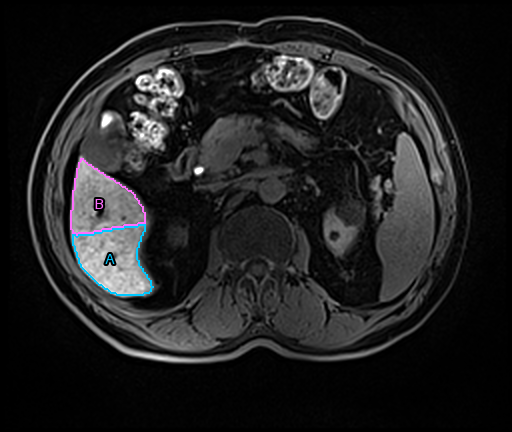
Hepatobiliary-phase MRI of the liver with Gd-EOB-DTPA, axial image, with regions outlined and lettered.
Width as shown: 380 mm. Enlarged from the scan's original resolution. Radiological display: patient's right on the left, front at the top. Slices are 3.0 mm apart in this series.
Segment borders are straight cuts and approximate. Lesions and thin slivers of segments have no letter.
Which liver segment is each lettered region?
A: segment 6
B: segment 5